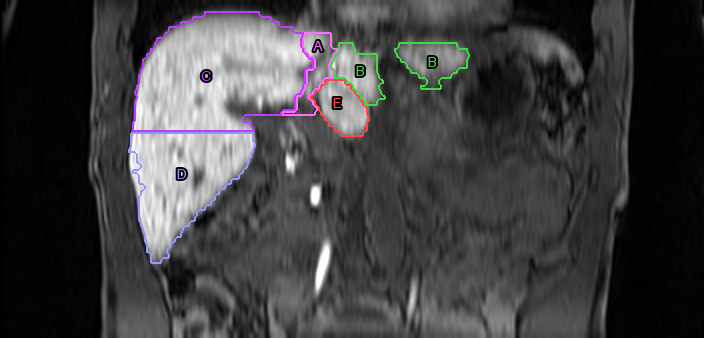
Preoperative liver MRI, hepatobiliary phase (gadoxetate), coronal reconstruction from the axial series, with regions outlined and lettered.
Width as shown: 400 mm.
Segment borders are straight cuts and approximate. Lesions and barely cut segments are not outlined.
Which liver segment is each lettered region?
A: segment 4
B: segment 2
C: segment 8
D: segment 5
E: segment 1